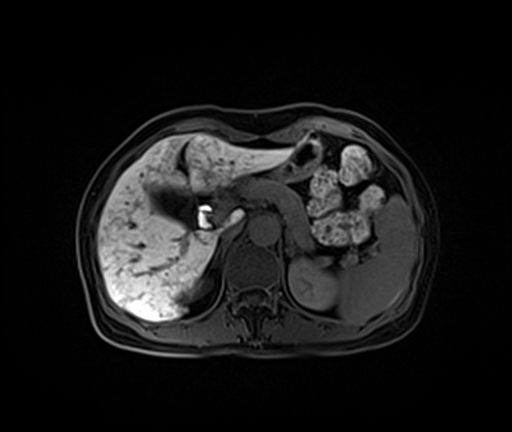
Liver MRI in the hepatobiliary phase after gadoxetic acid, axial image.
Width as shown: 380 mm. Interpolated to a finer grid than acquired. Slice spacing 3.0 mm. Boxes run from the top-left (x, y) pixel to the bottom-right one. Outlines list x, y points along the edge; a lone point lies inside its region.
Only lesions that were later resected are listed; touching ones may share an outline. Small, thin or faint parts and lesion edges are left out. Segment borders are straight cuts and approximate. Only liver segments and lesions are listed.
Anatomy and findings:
- Segment 3: (212, 162)
- Segment 4: (157, 168)
- Segment 5: (131, 231)
- Segment 6: (149, 289)